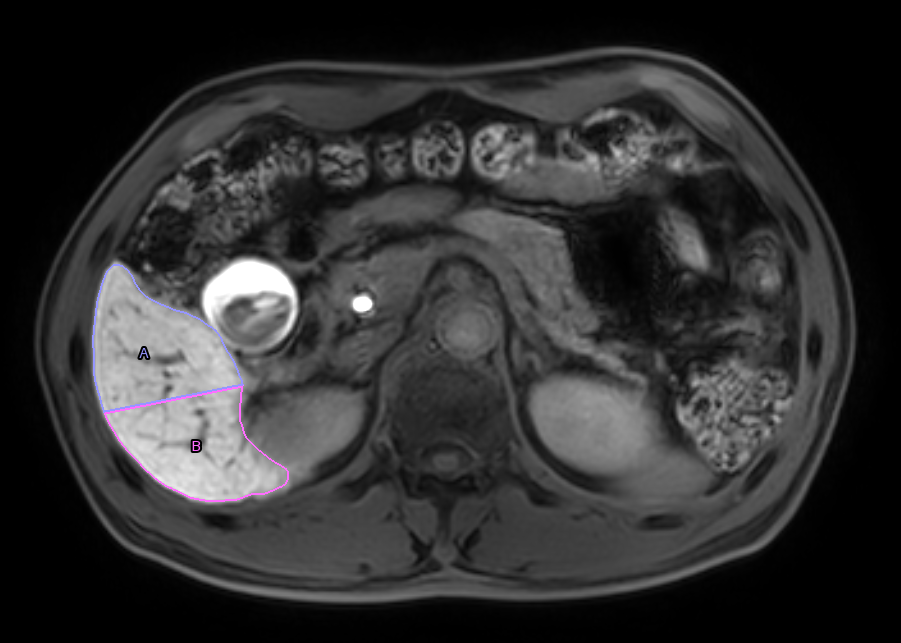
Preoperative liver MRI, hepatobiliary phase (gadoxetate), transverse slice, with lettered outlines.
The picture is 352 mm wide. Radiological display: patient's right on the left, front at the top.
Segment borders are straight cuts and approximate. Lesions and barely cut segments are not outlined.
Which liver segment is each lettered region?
A: segment V
B: segment VI